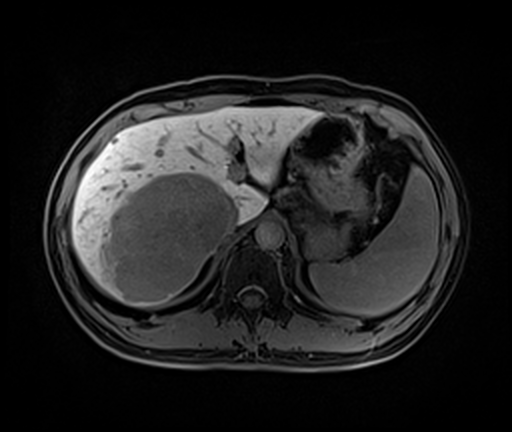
Preoperative liver MRI, hepatobiliary phase (gadoxetate), axial image.
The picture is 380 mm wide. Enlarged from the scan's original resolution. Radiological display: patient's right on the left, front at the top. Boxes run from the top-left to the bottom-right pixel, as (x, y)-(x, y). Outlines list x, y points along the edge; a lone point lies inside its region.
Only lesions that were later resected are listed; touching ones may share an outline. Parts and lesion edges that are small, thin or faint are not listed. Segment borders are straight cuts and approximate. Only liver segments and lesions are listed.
Segment 1 is seen at outline (226, 178) (236, 184) (249, 184) (259, 190) (267, 198) (265, 207) (255, 217) (240, 223) (238, 221) (238, 208) (220, 185) (222, 180). Segment 3 lies at (238, 106)-(319, 183). Segment 4 occupies outline (228, 106) (237, 108) (239, 135) (234, 135) (225, 146) (229, 154) (227, 177) (220, 183) (174, 116) (203, 114). Segment 7 lies at (72, 200)-(237, 305). Segment 8 lies at outline (158, 118) (177, 120) (197, 153) (211, 168) (225, 195) (231, 198) (235, 209) (76, 199) (88, 168) (122, 130). The liver lesion is seen at (100, 174)-(235, 301), lying in segment 7 with extension into segment 8, longest diameter 112 mm here, darker than the surrounding parenchyma.